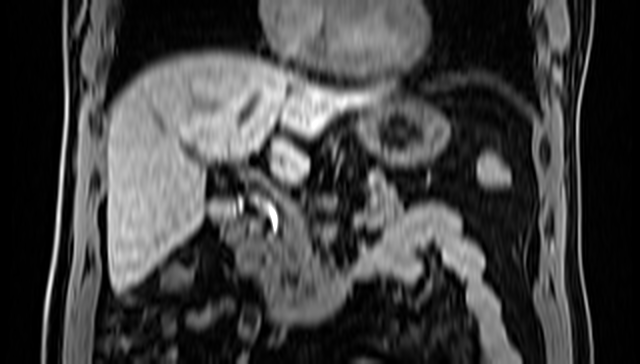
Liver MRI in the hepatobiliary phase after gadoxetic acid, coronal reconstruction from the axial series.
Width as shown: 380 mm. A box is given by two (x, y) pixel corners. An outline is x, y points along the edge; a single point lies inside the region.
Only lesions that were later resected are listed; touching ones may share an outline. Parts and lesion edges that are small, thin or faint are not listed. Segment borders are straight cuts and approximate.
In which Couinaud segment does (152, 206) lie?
Segment V.
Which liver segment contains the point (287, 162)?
Segment I.
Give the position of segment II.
Outline (290, 76) (293, 81) (304, 81) (307, 86) (324, 86) (327, 91) (358, 91) (361, 86) (390, 86) (391, 89) (376, 105) (349, 105) (346, 110) (337, 110) (315, 135) (291, 136) (286, 130) (280, 130).
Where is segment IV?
Outline (246, 56) (249, 56) (251, 61) (262, 61) (265, 66) (274, 66) (277, 71) (289, 76) (289, 89) (279, 125) (269, 132) (256, 151) (249, 151) (245, 156) (242, 150) (242, 127) (244, 112) (248, 107) (244, 102) (250, 94).
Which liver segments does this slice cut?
Segments I, II, IV, V and VIII.